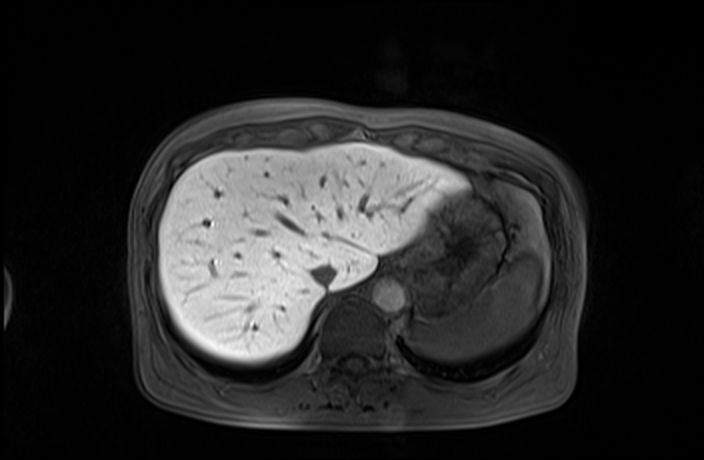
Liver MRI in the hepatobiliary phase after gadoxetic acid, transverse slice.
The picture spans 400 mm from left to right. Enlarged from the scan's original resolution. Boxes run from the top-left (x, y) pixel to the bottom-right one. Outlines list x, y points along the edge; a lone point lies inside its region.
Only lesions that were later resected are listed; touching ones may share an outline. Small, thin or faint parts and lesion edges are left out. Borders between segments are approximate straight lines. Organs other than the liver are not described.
Segment 1 is seen at outline 346,244 363,248 373,254 377,258 377,265 371,275 361,283 339,291 328,291 326,286 332,281 334,270 322,265 322,258 330,248. Segment 2 occupies (318, 144) to (469, 255). Segment 4 occupies outline 230,150 317,152 337,245 324,253 226,167 218,154. Segment 7 lies at (162, 276) to (321, 363). Segment 8 occupies outline 210,154 215,154 226,168 323,252 321,265 313,275 162,275 160,220 168,196 176,180.
This slice passes through no resected lesion.